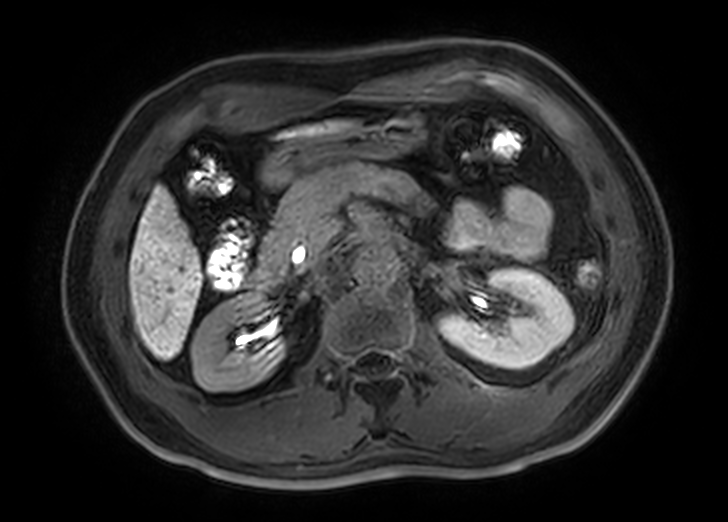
Gd-EOB-DTPA MRI, hepatobiliary phase, before liver resection, transverse slice.
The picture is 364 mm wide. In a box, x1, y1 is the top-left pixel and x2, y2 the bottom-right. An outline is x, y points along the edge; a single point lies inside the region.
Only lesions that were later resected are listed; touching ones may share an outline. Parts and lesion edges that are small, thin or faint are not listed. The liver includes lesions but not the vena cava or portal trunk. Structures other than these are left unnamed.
The liver is seen at outline 158,186 171,196 199,262 199,293 193,315 179,351 171,357 160,357 146,345 136,323 130,289 130,260 138,226. The right paraspinal muscle group lies at outline 306,392 331,394 335,398 334,418 343,418 352,400 369,406 371,417 355,424 363,430 359,439 337,457 262,459 222,447 206,435 206,422 218,414 263,408. The left paraspinal muscle group occupies outline 440,382 464,390 479,390 484,396 514,398 527,398 547,386 547,395 525,431 491,445 432,445 419,435 412,437 390,425 386,412 400,394 419,402 424,388.